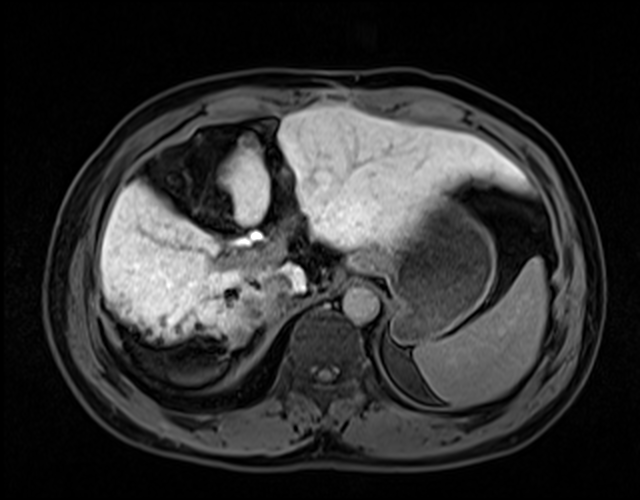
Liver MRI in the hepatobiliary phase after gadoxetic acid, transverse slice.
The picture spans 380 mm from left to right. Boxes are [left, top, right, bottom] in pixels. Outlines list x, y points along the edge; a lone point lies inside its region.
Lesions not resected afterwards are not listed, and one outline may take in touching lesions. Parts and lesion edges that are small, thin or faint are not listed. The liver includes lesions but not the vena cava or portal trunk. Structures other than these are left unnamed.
The liver is seen at outline 132,184 143,186 174,216 211,236 226,256 269,266 271,271 261,276 264,284 283,276 280,268 289,262 303,270 305,289 292,287 277,311 239,347 213,333 177,339 148,335 110,303 102,273 108,222 118,198 and outline 244,138 253,138 269,178 267,207 255,223 240,223 236,219 234,196 224,183 226,166 242,149 and outline 318,106 347,106 390,122 473,136 513,162 521,170 525,185 516,187 485,175 466,175 442,187 413,225 399,237 391,241 372,239 349,247 336,245 314,233 298,197 296,172 278,139 284,118. The spleen occupies outline 532,260 543,266 543,327 531,367 509,389 488,395 487,399 469,403 440,399 430,389 416,363 416,348 449,342 450,338 475,326 508,295 508,290 514,287 518,276. Lesion: outline 224,268 239,270 239,275 254,286 263,286 276,276 287,276 291,286 291,295 267,321 256,325 239,347 230,347 227,339 210,333 190,309 190,288 206,274, measuring 62 mm on this slice.